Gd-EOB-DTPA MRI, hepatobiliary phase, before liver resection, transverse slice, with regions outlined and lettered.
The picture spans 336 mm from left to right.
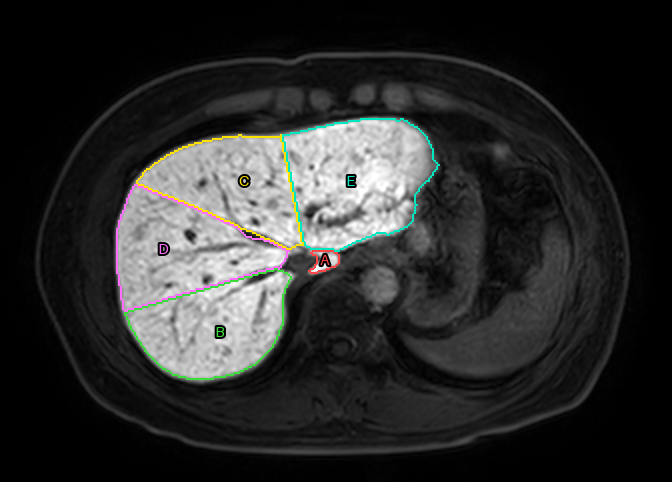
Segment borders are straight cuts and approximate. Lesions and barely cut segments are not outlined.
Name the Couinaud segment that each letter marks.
A: segment I
B: segment VII
C: segment IV
D: segment VIII
E: segment II